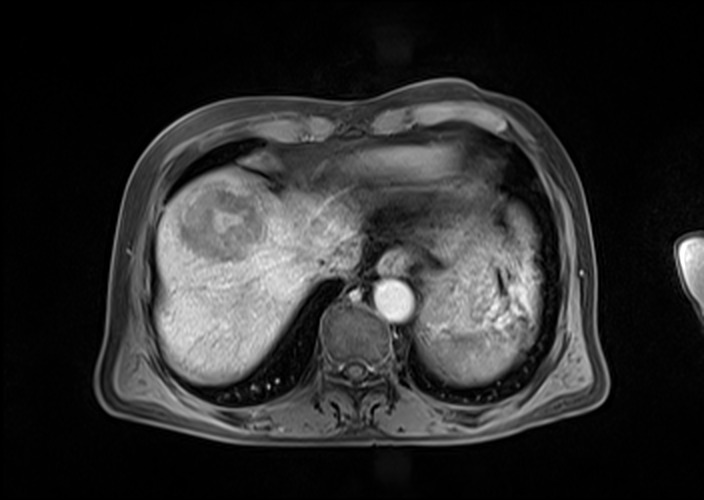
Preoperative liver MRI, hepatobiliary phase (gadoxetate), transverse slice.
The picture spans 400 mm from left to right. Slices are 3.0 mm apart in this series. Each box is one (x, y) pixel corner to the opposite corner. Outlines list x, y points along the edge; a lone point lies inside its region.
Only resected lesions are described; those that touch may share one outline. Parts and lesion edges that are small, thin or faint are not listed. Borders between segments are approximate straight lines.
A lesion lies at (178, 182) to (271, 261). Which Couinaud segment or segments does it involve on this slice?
Segment VIII with extension into segment IV.
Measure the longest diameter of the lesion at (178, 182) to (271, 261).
About 54 mm.
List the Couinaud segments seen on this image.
Segments II, IV, VII and VIII.
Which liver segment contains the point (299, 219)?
Segment IV.
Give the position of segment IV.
Outline 228,170 255,178 276,198 301,194 317,202 327,210 333,226 333,245 321,257 316,257 194,187 200,180.
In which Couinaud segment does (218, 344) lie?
Segment VII.
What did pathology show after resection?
Hepatocellular carcinoma.